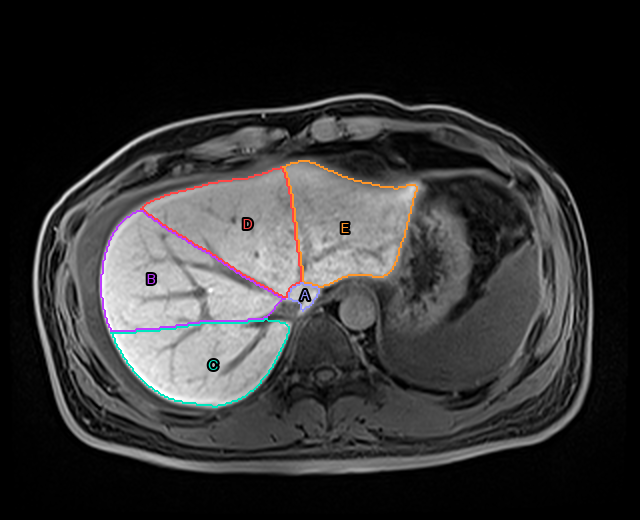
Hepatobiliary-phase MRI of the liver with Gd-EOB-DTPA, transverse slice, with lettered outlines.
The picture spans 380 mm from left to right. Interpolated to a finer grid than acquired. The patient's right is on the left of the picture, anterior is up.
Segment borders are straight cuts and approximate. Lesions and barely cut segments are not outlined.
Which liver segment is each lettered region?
A: segment I (caudate lobe)
B: segment VIII (right anterior section, superior)
C: segment VII (right posterior section, superior)
D: segment IV (left medial section)
E: segment II (left lateral section, superior)